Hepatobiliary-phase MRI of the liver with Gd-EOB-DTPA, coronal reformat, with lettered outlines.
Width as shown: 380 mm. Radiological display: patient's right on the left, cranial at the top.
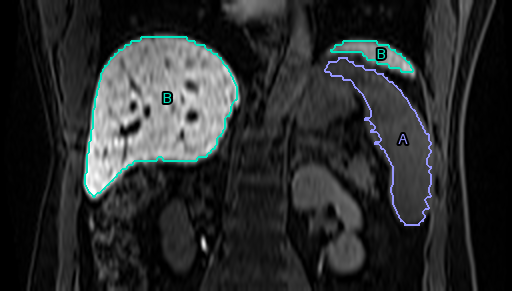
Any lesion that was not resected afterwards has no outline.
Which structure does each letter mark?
A: spleen
B: liver